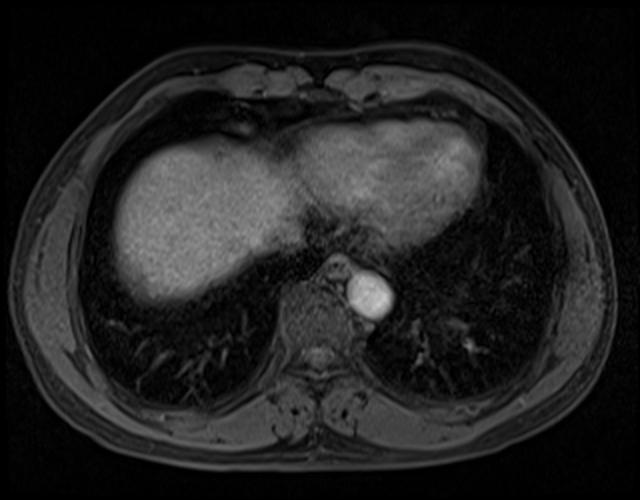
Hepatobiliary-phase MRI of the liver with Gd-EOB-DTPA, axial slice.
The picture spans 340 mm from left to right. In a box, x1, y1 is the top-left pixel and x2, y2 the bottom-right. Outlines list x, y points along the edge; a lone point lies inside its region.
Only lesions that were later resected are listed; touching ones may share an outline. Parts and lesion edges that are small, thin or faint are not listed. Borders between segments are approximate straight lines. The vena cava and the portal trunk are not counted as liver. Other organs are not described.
{"liver": "x1=118 y1=148 x2=291 y2=293"}
No lesion that was later resected is cut by this slice.